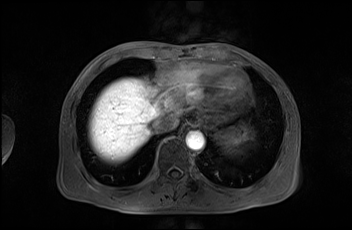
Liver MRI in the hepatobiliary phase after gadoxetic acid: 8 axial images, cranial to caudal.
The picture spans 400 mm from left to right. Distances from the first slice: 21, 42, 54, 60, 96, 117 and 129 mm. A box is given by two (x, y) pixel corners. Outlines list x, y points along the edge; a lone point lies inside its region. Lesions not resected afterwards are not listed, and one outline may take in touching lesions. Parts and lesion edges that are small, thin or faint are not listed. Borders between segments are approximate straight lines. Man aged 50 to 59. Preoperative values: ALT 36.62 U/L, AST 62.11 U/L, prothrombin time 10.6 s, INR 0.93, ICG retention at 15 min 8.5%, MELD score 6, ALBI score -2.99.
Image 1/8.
Cuts segments IV, VII and VIII.
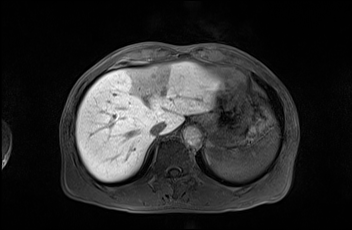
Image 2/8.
Cuts segments I, II, IV, VII and VIII.
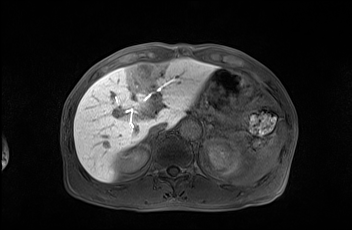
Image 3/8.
Cuts segments I, II, IV, VII and VIII. Lesion at (136, 64)-(154, 80), in segment IV, 23 mm across on this slice.
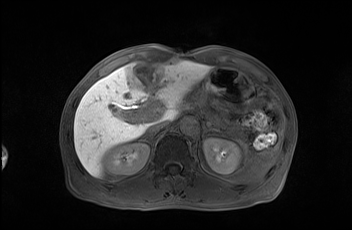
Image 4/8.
Cuts segments I, III, IV, V and VI. Lesion at (132, 63)-(157, 87), located in segment IV, longest diameter 33 mm here, hypointense to the surrounding liver.
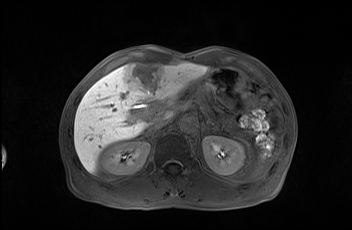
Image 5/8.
Cuts segments I, III, IV, V and VI. Lesion at (132, 64)-(157, 85), lying in segment IV with extension into segment III, measuring 30 mm on this slice, darker than the surrounding parenchyma.
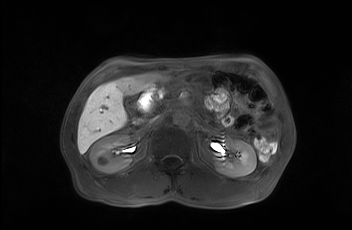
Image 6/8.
Cuts segments IV, V and VI.
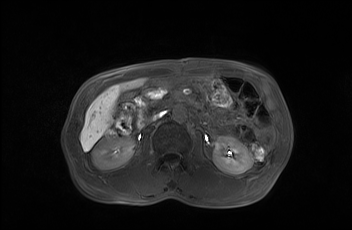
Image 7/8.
Cuts the liver.
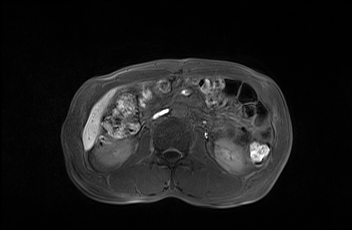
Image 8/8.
Cuts the liver.
Impression: lesion in segment IV, up to 33 mm across; later resected. Pathology after resection: intrahepatic cholangiocarcinoma.
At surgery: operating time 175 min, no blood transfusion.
No post-hepatectomy liver failure of grade B or C was recorded.